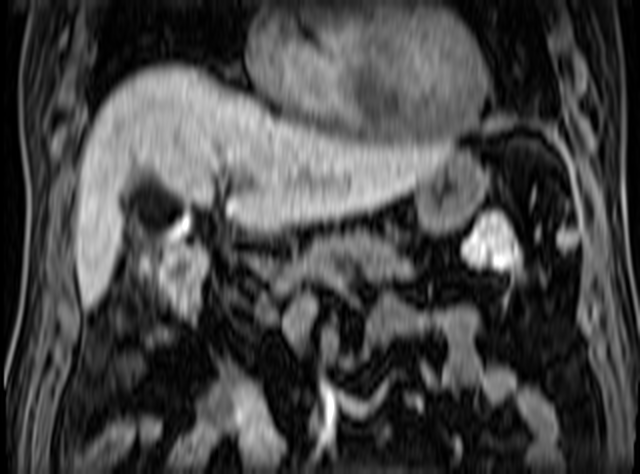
Gd-EOB-DTPA MRI, hepatobiliary phase, before liver resection, coronal reconstruction from the axial series.
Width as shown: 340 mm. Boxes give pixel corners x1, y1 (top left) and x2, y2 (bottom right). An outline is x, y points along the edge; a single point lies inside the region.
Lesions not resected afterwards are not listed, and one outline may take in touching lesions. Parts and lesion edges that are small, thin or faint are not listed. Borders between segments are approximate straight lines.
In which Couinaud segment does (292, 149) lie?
Segment II.
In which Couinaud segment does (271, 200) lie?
Segment III.
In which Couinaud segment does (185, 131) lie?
Segment IV.
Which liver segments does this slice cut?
Segments II, III, IV, V and VIII.
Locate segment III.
Outline 253,171 435,171 435,176 411,183 404,196 391,196 382,210 319,216 316,223 293,223 290,229 241,229 238,223 226,222 224,199 227,191 242,191 244,178 250,178.
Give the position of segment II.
Outline 274,119 300,125 303,132 322,132 325,138 352,138 355,145 432,145 435,138 446,138 451,149 435,170 254,170 272,143 276,130.